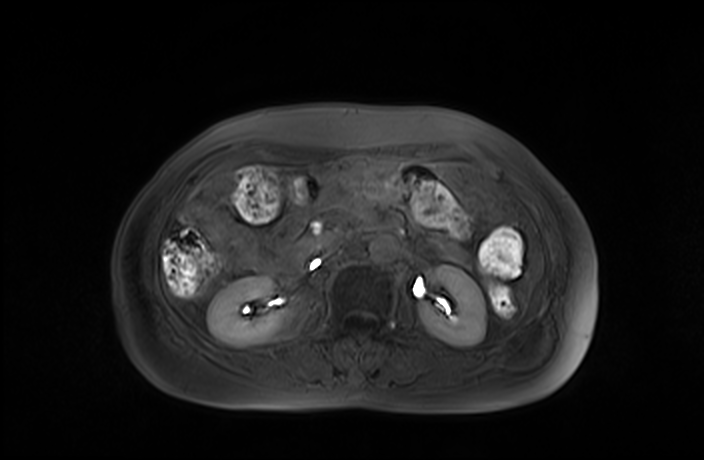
Gadoxetic acid (Gd-EOB-DTPA) enhanced liver MRI, hepatobiliary phase, axial slice.
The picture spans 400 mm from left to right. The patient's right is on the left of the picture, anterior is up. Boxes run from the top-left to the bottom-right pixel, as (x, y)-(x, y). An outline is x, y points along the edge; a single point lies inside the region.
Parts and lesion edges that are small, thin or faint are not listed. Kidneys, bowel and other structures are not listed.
The right paraspinal muscle group (erector spinae) lies at (297, 362). Left paraspinal muscle group (erector spinae): (402, 363).